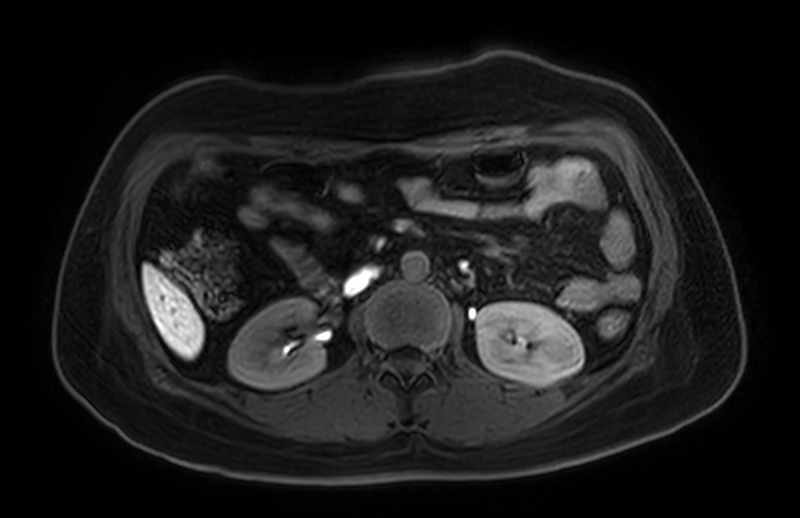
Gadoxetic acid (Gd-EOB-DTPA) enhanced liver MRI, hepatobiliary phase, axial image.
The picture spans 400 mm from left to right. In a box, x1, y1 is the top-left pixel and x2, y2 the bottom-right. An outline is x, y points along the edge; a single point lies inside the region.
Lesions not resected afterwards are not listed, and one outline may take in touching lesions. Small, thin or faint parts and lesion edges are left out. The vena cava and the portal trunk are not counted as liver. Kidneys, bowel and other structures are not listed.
Liver: outline 144,266 155,268 175,286 199,316 203,339 191,357 178,353 158,329 144,291. Right paraspinal muscle group (erector spinae): outline 342,378 365,382 364,406 372,405 372,382 393,392 395,405 389,410 387,425 377,435 304,435 260,419 248,407 248,396 264,402 287,402 309,394 315,400. The left paraspinal muscle group (erector spinae) occupies outline 456,380 485,380 498,390 530,398 563,390 567,399 561,409 525,427 489,437 448,439 426,427 426,418 414,411 414,400 426,392 437,392 445,402 448,388.
This slice passes through no resected lesion.